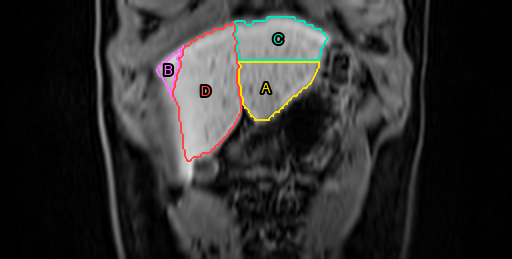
Gd-EOB-DTPA MRI, hepatobiliary phase, before liver resection, coronal reformatted image, with regions outlined and lettered.
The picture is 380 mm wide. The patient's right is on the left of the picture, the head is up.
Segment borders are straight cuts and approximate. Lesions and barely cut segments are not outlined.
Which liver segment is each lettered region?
A: segment III
B: segment VIII
C: segment II
D: segment IV